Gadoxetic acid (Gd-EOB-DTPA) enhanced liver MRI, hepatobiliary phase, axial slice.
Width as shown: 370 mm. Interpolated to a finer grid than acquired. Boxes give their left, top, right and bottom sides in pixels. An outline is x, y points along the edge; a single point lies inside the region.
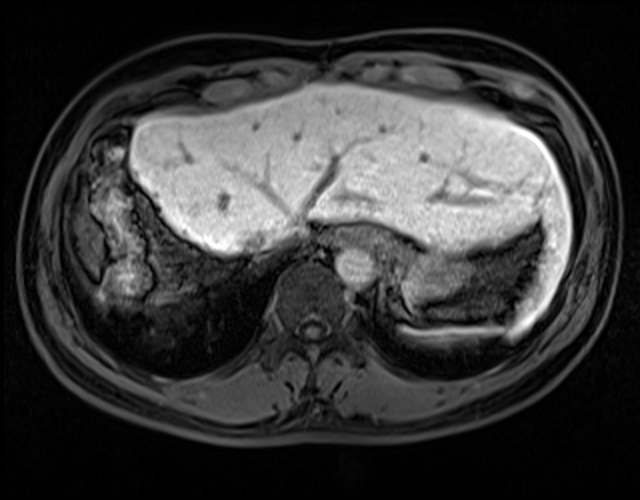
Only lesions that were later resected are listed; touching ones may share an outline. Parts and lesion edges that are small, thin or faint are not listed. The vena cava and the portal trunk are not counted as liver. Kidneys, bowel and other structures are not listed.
The liver occupies outline (314, 84) (351, 84) (465, 106) (519, 126) (549, 152) (569, 208) (569, 243) (551, 299) (533, 321) (522, 323) (522, 314) (552, 249) (539, 209) (527, 229) (509, 237) (449, 247) (371, 217) (302, 217) (305, 231) (288, 225) (277, 237) (228, 253) (180, 233) (130, 165) (134, 134) (150, 116) (219, 114).
This slice passes through no resected lesion.